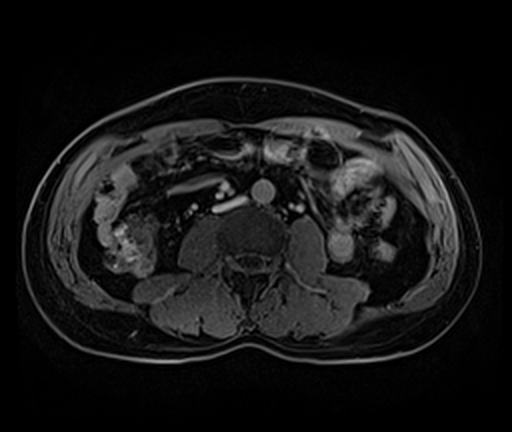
Hepatobiliary-phase MRI of the liver with Gd-EOB-DTPA, axial image.
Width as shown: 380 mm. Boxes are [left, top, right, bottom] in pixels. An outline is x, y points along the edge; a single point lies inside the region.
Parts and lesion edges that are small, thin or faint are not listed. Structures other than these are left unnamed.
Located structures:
- Right back muscle group (paraspinal): [150, 276, 243, 337]
- Left back muscle group (paraspinal): [256, 280, 349, 337]